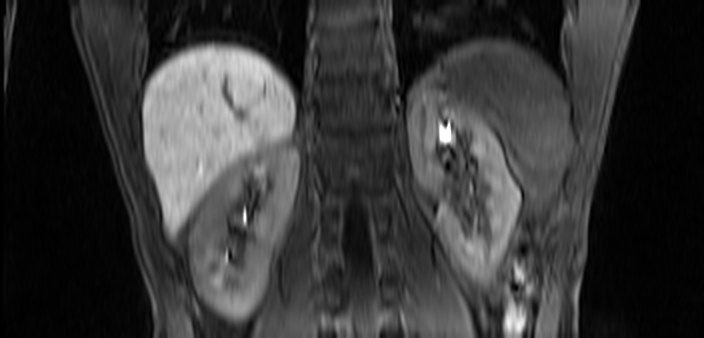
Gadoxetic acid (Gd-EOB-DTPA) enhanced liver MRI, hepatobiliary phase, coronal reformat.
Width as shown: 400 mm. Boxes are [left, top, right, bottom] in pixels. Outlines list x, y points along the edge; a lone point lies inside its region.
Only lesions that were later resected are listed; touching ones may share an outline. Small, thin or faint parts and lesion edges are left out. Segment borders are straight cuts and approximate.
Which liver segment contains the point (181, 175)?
Segment 6.
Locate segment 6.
Outline 144,148 271,148 271,151 247,152 232,168 223,168 217,175 217,183 207,186 207,194 199,196 191,215 169,242 162,220 164,212 160,196 144,162.
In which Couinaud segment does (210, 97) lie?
Segment 7.
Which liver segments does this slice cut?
Segments 6 and 7.
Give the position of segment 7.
[142, 48, 295, 147].